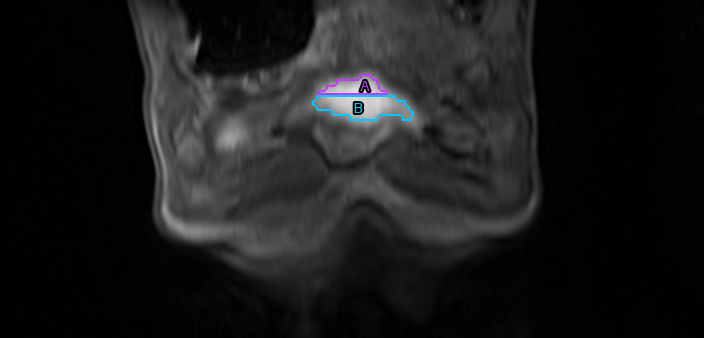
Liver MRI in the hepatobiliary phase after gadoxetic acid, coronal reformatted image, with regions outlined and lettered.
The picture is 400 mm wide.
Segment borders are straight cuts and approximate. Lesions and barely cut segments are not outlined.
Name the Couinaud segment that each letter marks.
A: segment II
B: segment III